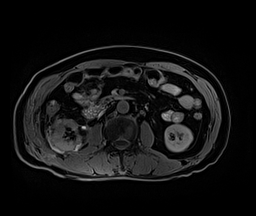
Gadoxetic acid (Gd-EOB-DTPA) enhanced liver MRI, hepatobiliary phase, axial image.
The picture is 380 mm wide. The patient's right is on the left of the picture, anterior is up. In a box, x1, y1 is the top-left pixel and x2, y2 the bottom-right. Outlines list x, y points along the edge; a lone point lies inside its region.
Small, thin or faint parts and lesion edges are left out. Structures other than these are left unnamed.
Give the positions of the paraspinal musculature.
The right paraspinal musculature is seen at x1=65 y1=152 x2=118 y2=174. The left paraspinal musculature occupies x1=124 y1=153 x2=180 y2=174.